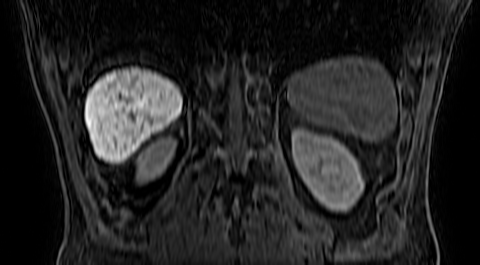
Gd-EOB-DTPA MRI, hepatobiliary phase, before liver resection, coronal reconstruction from the axial series.
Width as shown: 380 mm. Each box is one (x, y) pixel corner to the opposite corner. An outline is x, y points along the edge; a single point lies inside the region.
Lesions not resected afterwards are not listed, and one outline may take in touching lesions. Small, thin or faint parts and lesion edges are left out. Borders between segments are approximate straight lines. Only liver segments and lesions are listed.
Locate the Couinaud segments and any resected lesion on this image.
S6: (117, 125). S7: (131, 81).
No resected lesion lies on this slice.